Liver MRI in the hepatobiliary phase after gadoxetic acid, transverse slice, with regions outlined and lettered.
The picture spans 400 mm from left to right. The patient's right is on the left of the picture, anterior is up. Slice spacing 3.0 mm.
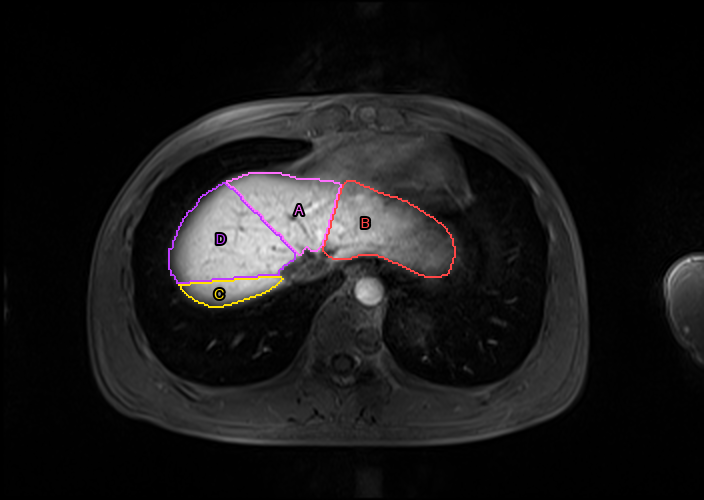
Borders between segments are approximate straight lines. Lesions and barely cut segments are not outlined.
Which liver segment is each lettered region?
A: S4
B: S2
C: S7
D: S8